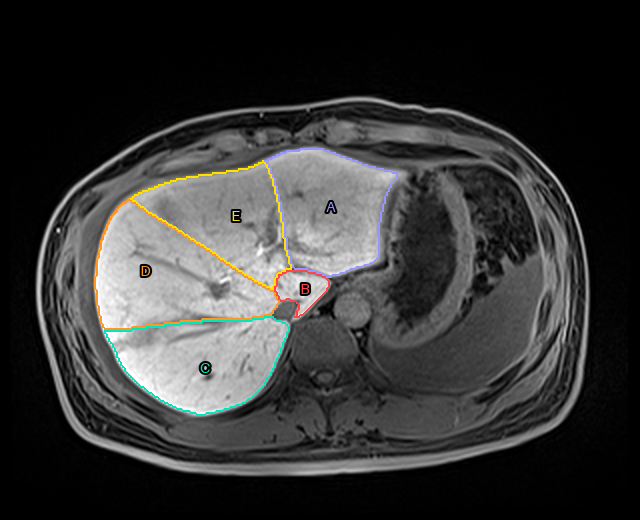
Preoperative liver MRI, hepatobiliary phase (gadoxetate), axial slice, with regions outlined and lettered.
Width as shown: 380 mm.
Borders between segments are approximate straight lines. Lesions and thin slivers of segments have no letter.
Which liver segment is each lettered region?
A: S2
B: S1
C: S7
D: S8
E: S4